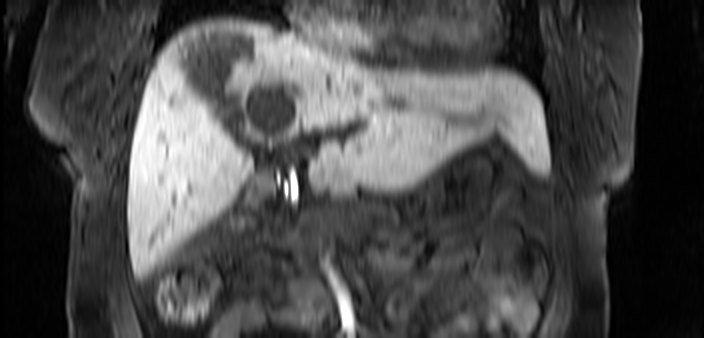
Preoperative liver MRI, hepatobiliary phase (gadoxetate), coronal reformat.
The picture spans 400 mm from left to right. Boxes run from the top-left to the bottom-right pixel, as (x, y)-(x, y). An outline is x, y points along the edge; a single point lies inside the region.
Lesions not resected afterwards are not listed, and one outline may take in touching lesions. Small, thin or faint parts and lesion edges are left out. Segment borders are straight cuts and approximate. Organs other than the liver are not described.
Anatomy and findings:
- Couinaud segment I: outline (327, 137) (334, 137) (341, 143) (343, 167) (351, 180) (357, 180) (357, 194) (316, 194) (306, 178) (308, 159) (316, 157)
- Couinaud segment II: outline (359, 68) (386, 69) (389, 74) (476, 74) (479, 69) (518, 74) (533, 85) (543, 101) (549, 142) (509, 142) (496, 126) (489, 126) (476, 142) (349, 142) (346, 127) (354, 93) (352, 70)
- Couinaud segment III: outline (347, 142) (473, 143) (473, 146) (461, 147) (451, 157) (445, 157) (438, 168) (425, 175) (424, 184) (415, 184) (412, 189) (391, 189) (389, 194) (376, 194) (374, 189) (361, 189) (358, 180) (351, 179) (346, 172) (344, 143) and outline (510, 143) (549, 143) (549, 172) (539, 179) (528, 167) (526, 159) (518, 157) (518, 149) (511, 147)
- Couinaud segment IV: outline (284, 37) (316, 42) (319, 48) (329, 48) (333, 58) (350, 58) (359, 64) (351, 70) (353, 93) (349, 120) (340, 131) (332, 131) (327, 126) (325, 131) (284, 136)
- Couinaud segment V: outline (130, 143) (269, 146) (247, 154) (245, 162) (251, 167) (227, 204) (199, 226) (179, 252) (158, 268) (151, 268) (142, 279) (148, 223) (142, 220) (138, 209) (142, 202) (126, 179) (132, 167)
- Couinaud segment VI: outline (126, 180) (133, 194) (141, 202) (137, 207) (141, 212) (141, 220) (147, 223) (145, 228) (147, 236) (143, 239) (141, 249) (141, 257) (145, 260) (141, 279) (136, 278) (136, 270) (128, 246)
- Couinaud segment VIII: outline (207, 16) (242, 16) (245, 21) (264, 21) (275, 37) (283, 37) (285, 72) (281, 91) (281, 141) (130, 142) (148, 70) (162, 48) (166, 48) (185, 26) (191, 26) (193, 21) (204, 21)
- Hepatic lesion: (178, 16)-(257, 94) and (208, 90)-(289, 142); located in Couinaud segment VIII; 52 mm across on this slice (largest piece); darker than the surrounding parenchyma